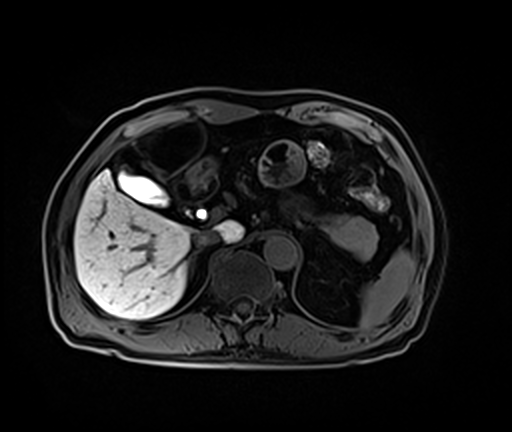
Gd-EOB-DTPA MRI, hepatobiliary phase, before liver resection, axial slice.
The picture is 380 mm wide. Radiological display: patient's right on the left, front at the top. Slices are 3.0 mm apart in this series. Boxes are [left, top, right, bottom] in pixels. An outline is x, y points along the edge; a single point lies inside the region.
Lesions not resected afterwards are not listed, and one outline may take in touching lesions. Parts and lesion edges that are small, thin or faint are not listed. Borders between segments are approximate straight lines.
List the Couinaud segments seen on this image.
Segments 1, 5 and 6.
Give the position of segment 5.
Outline 104,170 109,172 116,192 138,206 183,226 189,234 189,243 74,245 76,218 84,194 92,180.
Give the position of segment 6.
Outline 106,244 189,244 181,258 185,264 185,285 179,299 165,311 143,319 120,317 100,307 78,279 74,246.
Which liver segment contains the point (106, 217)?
Segment 5.
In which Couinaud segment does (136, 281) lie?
Segment 6.